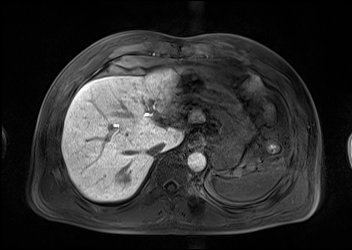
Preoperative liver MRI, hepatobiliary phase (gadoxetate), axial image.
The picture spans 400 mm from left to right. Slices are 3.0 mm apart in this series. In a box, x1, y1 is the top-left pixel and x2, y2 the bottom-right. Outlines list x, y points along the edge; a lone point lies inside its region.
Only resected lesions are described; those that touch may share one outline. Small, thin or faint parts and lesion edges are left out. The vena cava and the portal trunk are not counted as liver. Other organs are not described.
Anatomy and findings:
- Liver: x1=62 y1=70 x2=183 y2=200
- Spleen: x1=215 y1=167 x2=281 y2=198
- Focal liver lesion: x1=115 y1=169 x2=131 y2=186; 23 mm across on this slice; hypointense relative to the liver